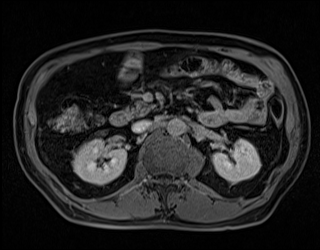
Gd-EOB-DTPA MRI, hepatobiliary phase, before liver resection, axial slice.
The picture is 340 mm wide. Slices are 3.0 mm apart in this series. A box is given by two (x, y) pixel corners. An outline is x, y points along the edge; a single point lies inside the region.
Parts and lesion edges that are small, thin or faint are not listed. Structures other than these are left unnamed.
{"right paraspinal muscle group": "(86, 191)-(160, 217)", "left paraspinal muscle group": "(168, 189)-(239, 221)"}